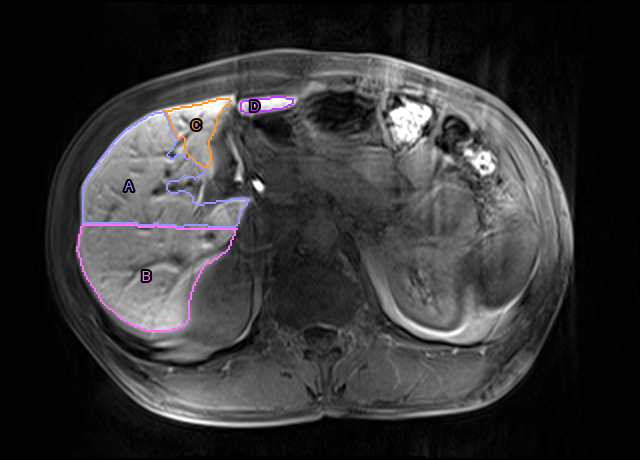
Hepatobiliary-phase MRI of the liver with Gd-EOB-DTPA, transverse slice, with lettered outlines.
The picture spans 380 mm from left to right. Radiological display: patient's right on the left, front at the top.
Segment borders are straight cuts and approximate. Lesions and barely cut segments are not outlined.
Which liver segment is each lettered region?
A: S5
B: S6
C: S4
D: S3